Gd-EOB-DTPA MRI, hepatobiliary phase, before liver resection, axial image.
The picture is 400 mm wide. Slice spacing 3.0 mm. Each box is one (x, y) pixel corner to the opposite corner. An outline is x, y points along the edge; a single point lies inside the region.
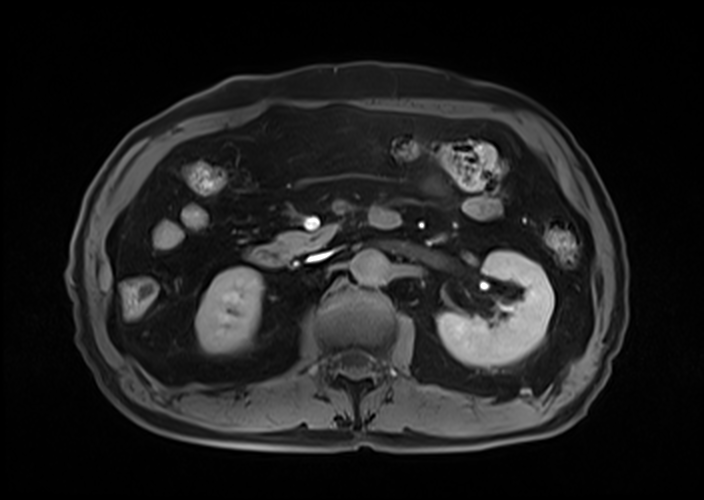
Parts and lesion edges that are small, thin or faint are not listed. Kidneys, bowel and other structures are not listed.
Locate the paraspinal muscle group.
The right paraspinal muscle group occupies outline 300,384 313,384 314,402 325,402 332,392 341,392 349,415 342,419 338,413 335,429 308,429 305,421 295,429 244,429 210,425 186,413 188,400 215,402 289,394. Left paraspinal muscle group: outline 394,386 444,404 527,404 533,413 517,423 461,433 426,433 409,425 403,429 368,429 372,418 362,417 362,400 381,390 381,401 391,404.